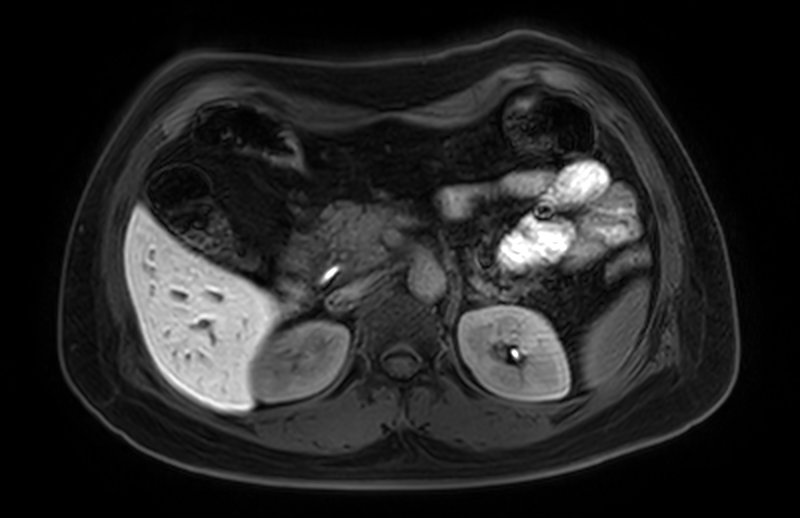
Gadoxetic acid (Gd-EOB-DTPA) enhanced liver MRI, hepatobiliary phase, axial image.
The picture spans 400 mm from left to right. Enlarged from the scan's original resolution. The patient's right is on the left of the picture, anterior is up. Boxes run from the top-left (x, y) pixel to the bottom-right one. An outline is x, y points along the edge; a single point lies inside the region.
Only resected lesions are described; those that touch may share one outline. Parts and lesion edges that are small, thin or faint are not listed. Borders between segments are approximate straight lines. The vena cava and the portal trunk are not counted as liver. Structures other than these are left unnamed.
The liver occupies (124, 208) to (273, 409). The spleen is seen at (586, 280) to (647, 381). The right back muscle group (paraspinal) occupies outline 354,384 357,399 368,406 376,403 378,390 395,396 393,423 384,421 381,435 365,445 333,451 298,449 268,441 252,429 258,418 277,422 319,416. Left back muscle group (paraspinal): (412, 388) to (553, 449).
No lesion that was later resected is cut by this slice.